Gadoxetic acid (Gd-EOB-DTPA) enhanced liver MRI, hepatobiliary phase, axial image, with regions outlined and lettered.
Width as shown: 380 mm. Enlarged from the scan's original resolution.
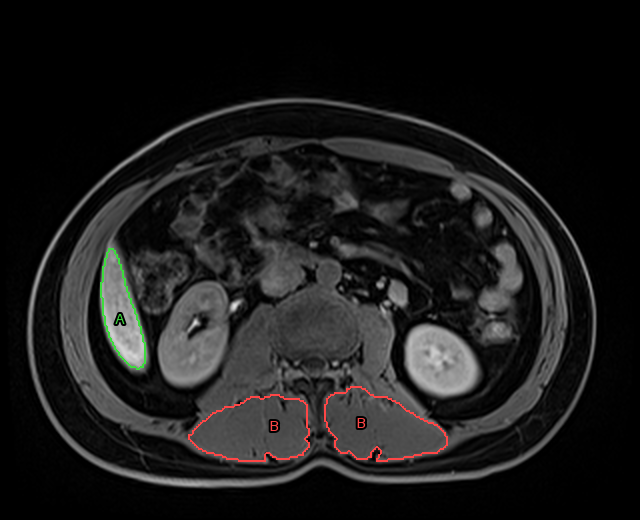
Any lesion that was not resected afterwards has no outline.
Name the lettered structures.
A: liver
B: paraspinal muscle group (erector spinae)